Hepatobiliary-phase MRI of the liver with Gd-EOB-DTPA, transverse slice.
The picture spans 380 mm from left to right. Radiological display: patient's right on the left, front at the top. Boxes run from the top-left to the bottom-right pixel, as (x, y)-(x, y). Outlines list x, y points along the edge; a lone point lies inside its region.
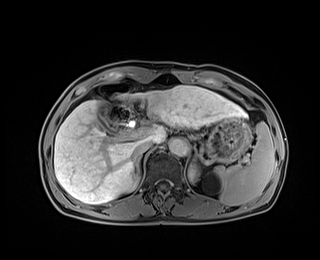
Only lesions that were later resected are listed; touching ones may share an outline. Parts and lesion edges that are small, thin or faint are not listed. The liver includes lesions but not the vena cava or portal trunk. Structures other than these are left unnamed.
Liver: outline (177, 85) (198, 86) (218, 93) (240, 106) (248, 118) (226, 117) (199, 128) (166, 125) (166, 135) (161, 142) (144, 140) (132, 149) (133, 180) (118, 197) (106, 202) (84, 202) (69, 194) (57, 181) (53, 156) (55, 137) (80, 104) (97, 101) (93, 124) (113, 141) (136, 142) (157, 123) (148, 117) (144, 100) (117, 96) (162, 91). The spleen lies at outline (261, 123) (267, 129) (272, 147) (271, 169) (268, 178) (260, 189) (247, 200) (229, 204) (222, 199) (226, 186) (227, 171) (235, 166) (243, 169) (250, 165) (256, 148) (256, 141) (258, 140) (257, 125).
No lesion that was later resected is cut by this slice.